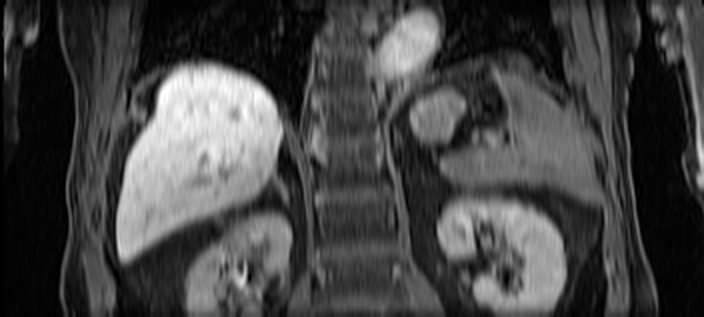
Gd-EOB-DTPA MRI, hepatobiliary phase, before liver resection, coronal reformatted image.
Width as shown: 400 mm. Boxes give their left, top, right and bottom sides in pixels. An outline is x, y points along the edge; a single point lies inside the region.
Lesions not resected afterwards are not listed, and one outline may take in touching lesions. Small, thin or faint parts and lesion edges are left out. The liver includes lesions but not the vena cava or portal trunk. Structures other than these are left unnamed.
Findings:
- Liver: outline (181, 63) (218, 63) (221, 69) (230, 69) (233, 74) (246, 74) (271, 96) (277, 120) (281, 122) (273, 167) (250, 200) (239, 200) (236, 205) (211, 210) (208, 216) (185, 221) (173, 231) (165, 231) (162, 237) (149, 242) (140, 253) (134, 253) (124, 262) (116, 241) (116, 217) (126, 165) (138, 138) (154, 120) (162, 85)
- Spleen: outline (505, 79) (537, 85) (555, 101) (585, 154) (591, 194) (561, 189) (530, 173) (469, 179) (444, 167) (446, 159) (464, 159) (467, 153) (491, 148) (512, 153) (522, 146) (520, 133) (510, 125) (516, 117)
This slice passes through no resected lesion.